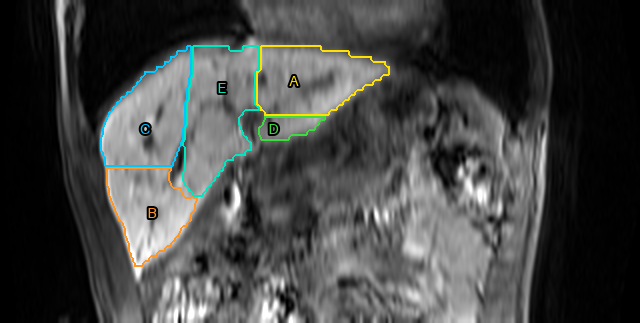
Gadoxetic acid (Gd-EOB-DTPA) enhanced liver MRI, hepatobiliary phase, coronal reformat, with regions outlined and lettered.
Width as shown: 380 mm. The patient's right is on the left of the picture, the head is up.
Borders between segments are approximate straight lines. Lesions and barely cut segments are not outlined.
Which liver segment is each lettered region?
A: segment II
B: segment V
C: segment VIII
D: segment III
E: segment IV